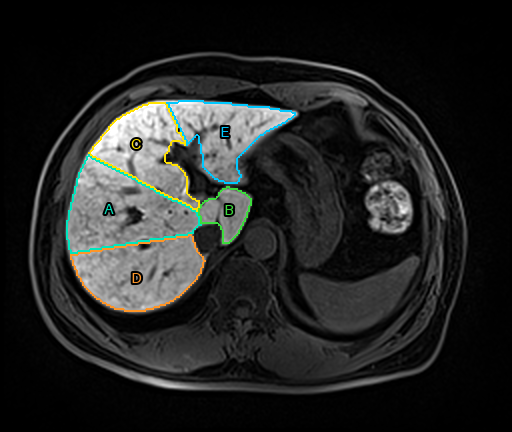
Hepatobiliary-phase MRI of the liver with Gd-EOB-DTPA, axial slice, with regions outlined and lettered.
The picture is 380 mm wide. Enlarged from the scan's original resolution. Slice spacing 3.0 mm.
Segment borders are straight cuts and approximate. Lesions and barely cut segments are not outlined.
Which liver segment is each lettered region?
A: segment VIII
B: segment I
C: segment IV
D: segment VII
E: segment III